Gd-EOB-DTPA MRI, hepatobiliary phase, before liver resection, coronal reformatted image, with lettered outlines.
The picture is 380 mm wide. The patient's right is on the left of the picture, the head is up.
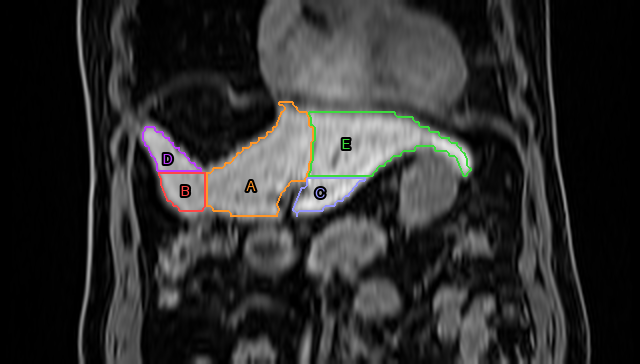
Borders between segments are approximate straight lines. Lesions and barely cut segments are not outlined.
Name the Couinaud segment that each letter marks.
A: segment IV
B: segment V
C: segment III
D: segment VIII
E: segment II